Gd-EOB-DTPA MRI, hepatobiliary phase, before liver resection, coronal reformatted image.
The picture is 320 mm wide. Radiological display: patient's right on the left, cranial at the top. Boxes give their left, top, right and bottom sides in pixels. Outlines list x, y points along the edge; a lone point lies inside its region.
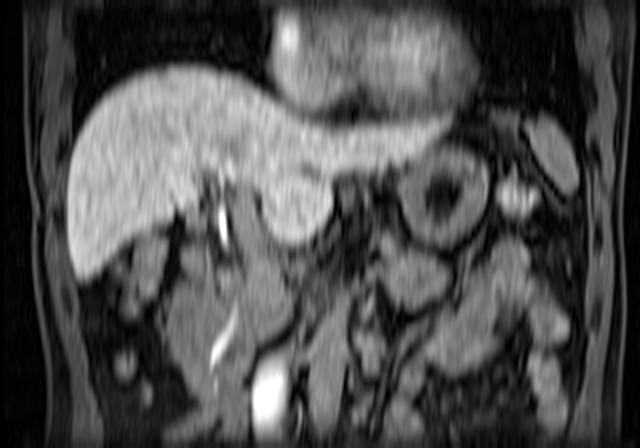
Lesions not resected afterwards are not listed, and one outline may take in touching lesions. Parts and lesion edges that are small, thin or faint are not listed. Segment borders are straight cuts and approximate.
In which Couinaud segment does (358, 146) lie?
Segment II.
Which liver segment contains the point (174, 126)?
Segment VIII.
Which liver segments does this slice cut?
Segments I, II, IV, V and VIII.
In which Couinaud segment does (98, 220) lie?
Segment V.